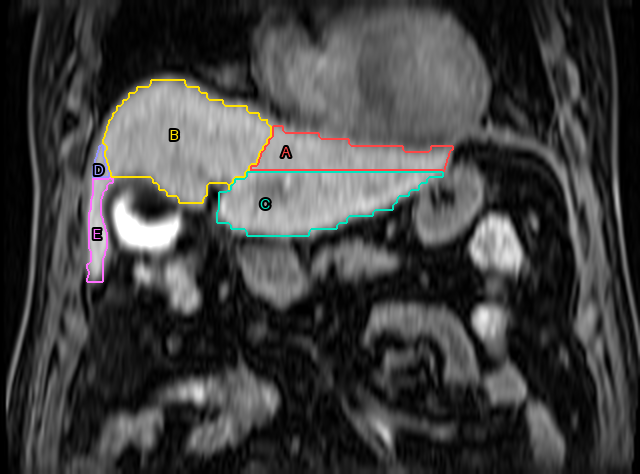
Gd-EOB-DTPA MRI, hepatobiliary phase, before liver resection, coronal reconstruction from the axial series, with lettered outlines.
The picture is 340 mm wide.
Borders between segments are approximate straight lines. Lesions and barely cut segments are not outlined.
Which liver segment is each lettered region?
A: Couinaud segment II
B: Couinaud segment IV
C: Couinaud segment III
D: Couinaud segment VIII
E: Couinaud segment V